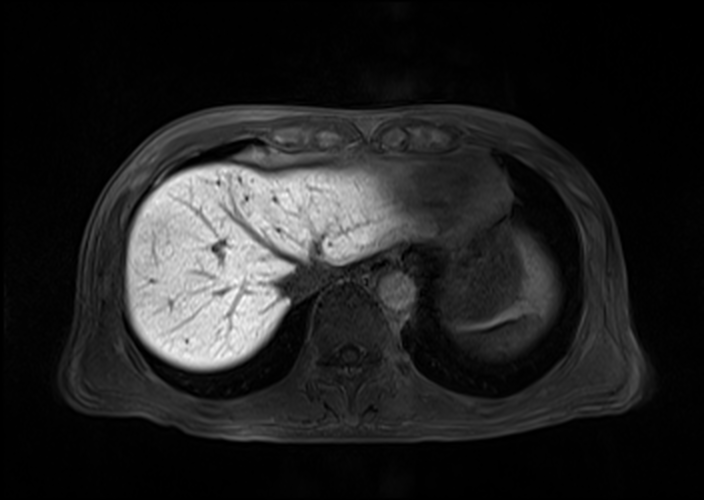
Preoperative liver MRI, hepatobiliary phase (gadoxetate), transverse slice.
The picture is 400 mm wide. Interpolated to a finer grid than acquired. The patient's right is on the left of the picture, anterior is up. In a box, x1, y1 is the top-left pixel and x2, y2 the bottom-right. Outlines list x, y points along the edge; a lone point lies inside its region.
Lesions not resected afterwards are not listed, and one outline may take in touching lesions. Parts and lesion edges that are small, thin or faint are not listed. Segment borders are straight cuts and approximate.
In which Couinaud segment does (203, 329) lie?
Segment VII.
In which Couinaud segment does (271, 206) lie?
Segment IV.
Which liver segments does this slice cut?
Segments II, IV, VII and VIII.
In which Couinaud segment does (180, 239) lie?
Segment VIII.
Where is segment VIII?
Outline 174,176 297,265 290,267 275,283 128,291 126,252 134,220 148,196.
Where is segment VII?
Outline 252,284 275,284 275,293 282,300 289,300 289,307 257,351 247,359 217,371 194,371 168,361 146,345 132,321 128,292.